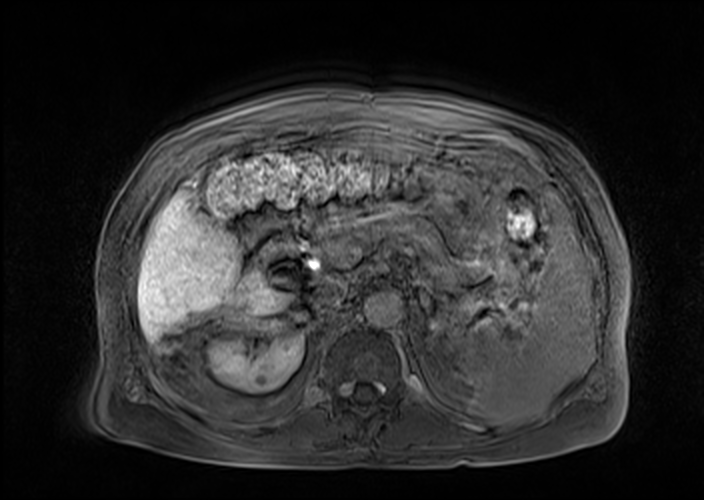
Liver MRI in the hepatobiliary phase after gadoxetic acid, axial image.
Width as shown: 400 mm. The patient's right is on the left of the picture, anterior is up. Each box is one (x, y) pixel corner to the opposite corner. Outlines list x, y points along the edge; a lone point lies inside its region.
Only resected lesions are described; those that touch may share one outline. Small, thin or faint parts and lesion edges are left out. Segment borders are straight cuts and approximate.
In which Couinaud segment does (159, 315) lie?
Segment 6.
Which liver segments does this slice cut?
Segments 5 and 6.
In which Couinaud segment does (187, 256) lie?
Segment 5.